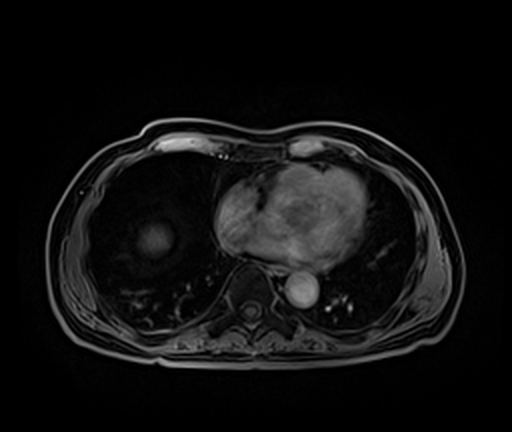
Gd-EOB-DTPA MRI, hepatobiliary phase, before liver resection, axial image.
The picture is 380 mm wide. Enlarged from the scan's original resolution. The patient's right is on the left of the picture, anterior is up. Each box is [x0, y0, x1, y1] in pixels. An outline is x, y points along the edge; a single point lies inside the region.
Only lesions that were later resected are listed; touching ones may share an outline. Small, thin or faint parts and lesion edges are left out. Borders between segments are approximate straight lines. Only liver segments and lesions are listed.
Segment VIII occupies [144, 230, 165, 249].
No resected lesion lies on this slice.